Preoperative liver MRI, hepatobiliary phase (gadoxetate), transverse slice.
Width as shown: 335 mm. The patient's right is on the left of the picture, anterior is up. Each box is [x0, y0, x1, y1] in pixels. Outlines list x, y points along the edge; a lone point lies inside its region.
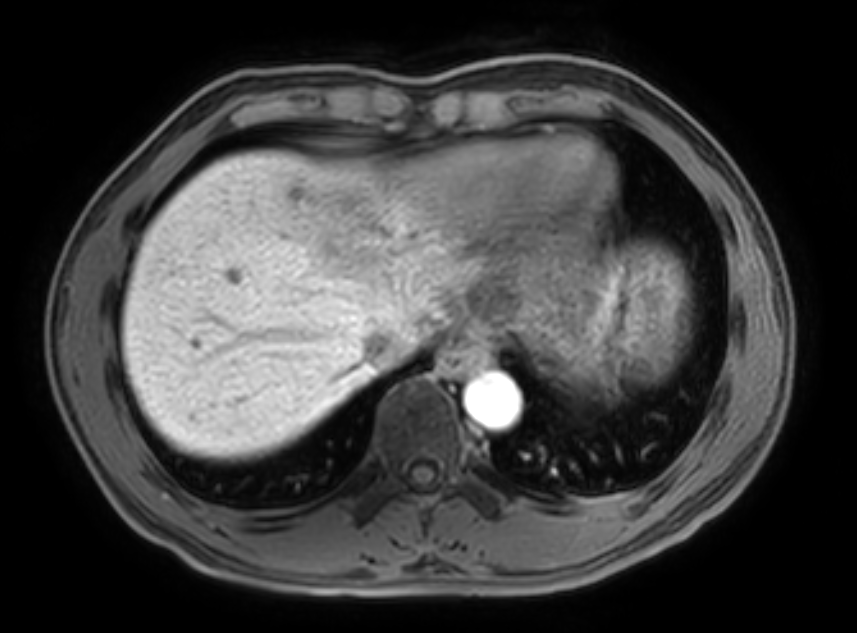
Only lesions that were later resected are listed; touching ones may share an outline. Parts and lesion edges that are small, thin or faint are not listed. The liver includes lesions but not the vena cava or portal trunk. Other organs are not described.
Anatomy and findings:
- Liver: outline 274,151 357,167 382,190 416,199 462,236 469,253 468,273 436,309 408,307 379,319 362,349 371,370 367,380 299,436 245,461 205,461 161,439 143,418 129,389 121,348 127,283 143,236 169,200 221,162 and point (495, 292)
- Lesion: outline 508,248 524,260 524,307 503,324 479,325 470,316 465,297 469,275 489,254; longest diameter 33 mm here; darker than the surrounding parenchyma